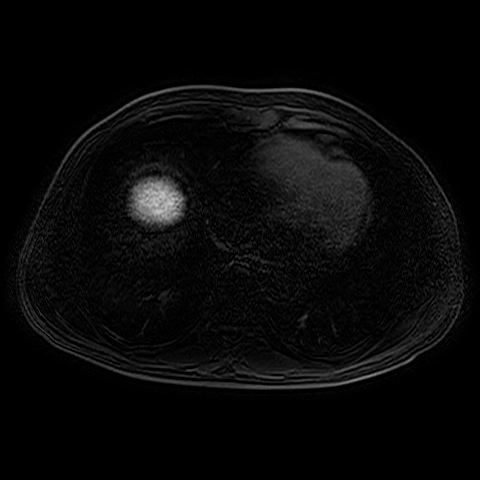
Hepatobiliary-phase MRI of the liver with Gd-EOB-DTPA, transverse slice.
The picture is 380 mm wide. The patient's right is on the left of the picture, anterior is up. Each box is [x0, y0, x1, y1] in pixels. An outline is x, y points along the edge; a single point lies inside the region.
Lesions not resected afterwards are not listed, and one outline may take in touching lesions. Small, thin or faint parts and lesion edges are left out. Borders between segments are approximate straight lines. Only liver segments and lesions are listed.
{"segment VIII": "outline 146,180 159,181 181,199 181,210 176,218 157,223 142,219 133,213 131,208 133,190 140,182"}
No lesion that was later resected is cut by this slice.